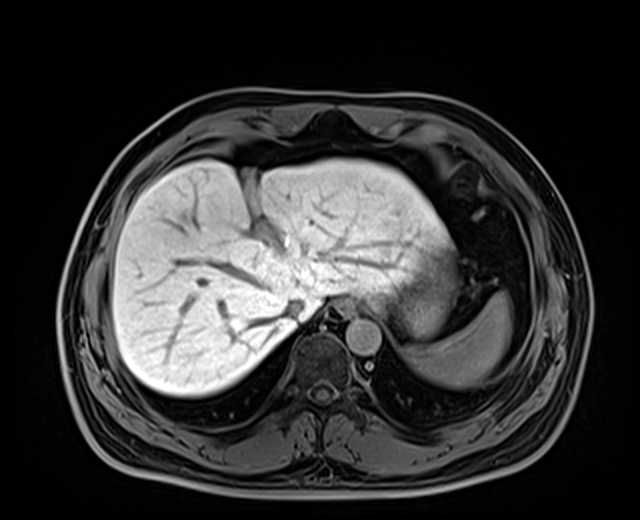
Liver MRI in the hepatobiliary phase after gadoxetic acid, axial image.
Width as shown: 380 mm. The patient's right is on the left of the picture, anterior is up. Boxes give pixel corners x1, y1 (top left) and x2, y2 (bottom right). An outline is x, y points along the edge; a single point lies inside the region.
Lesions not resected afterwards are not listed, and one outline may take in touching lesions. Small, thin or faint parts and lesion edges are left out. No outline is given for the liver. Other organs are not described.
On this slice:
- Spleen: outline 500,298 505,298 507,302 505,339 501,351 497,352 491,365 488,365 483,373 476,375 473,381 440,381 406,357 406,354 441,352 444,348 457,344